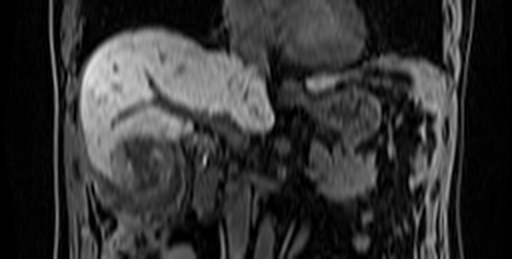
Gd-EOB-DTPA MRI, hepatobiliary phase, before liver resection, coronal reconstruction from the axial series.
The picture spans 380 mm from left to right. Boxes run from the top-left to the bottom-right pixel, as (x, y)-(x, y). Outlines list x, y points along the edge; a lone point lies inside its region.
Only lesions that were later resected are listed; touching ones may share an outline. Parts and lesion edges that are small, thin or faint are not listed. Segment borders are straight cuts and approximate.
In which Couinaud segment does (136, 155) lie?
Couinaud segment V.
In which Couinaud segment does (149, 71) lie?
Couinaud segment VIII.
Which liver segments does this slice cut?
Couinaud segments I, II, IV, V and VIII.
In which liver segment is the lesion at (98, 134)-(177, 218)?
Couinaud segment V.
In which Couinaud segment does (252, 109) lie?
Couinaud segment I.